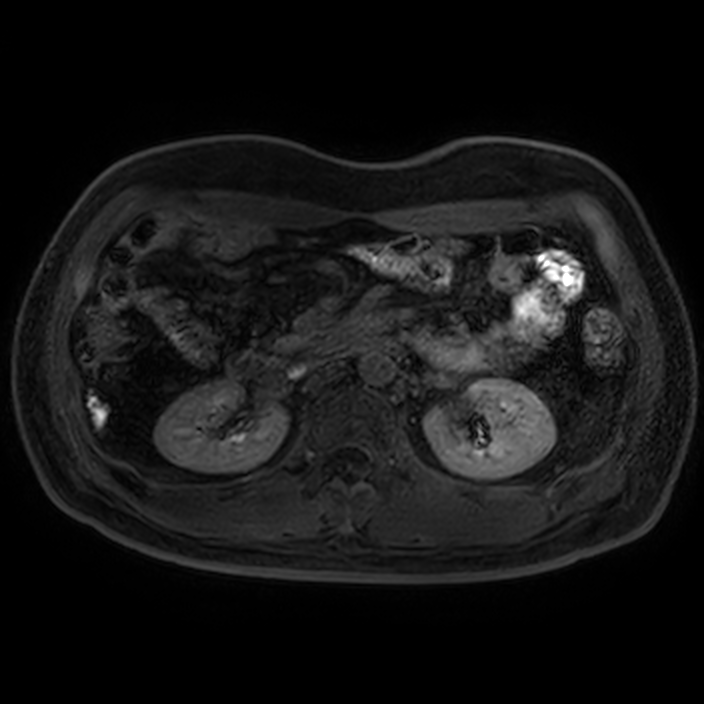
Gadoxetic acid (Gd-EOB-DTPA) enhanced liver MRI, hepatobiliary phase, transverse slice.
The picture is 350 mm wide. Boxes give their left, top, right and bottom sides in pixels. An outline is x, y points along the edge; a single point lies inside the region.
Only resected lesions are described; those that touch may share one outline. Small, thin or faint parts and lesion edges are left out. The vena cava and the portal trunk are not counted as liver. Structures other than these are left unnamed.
On this slice:
- Liver: left=88, top=394, right=107, bottom=429
- Right paraspinal musculature: left=162, top=474, right=345, bottom=537
- Left paraspinal musculature: left=356, top=486, right=545, bottom=543